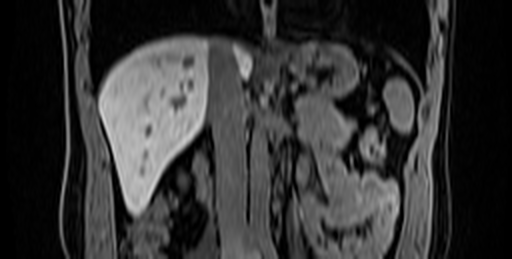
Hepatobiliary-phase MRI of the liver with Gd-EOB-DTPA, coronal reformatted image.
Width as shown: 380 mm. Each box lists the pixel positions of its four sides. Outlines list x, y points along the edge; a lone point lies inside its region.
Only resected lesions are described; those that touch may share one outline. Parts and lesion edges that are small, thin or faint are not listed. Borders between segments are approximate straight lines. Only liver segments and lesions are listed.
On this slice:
- Segment 1: outline (236, 49) (245, 49) (251, 57) (251, 71) (248, 76) (243, 76) (238, 67)
- Segment 6: outline (101, 93) (207, 93) (203, 120) (197, 132) (163, 167) (149, 195) (147, 205) (139, 213) (132, 213) (124, 201) (110, 138) (100, 112)
- Segment 7: outline (165, 36) (202, 36) (207, 41) (207, 92) (102, 92) (108, 74) (122, 57) (128, 57) (134, 49) (146, 45) (149, 40) (163, 40)
No lesion that was later resected is cut by this slice.